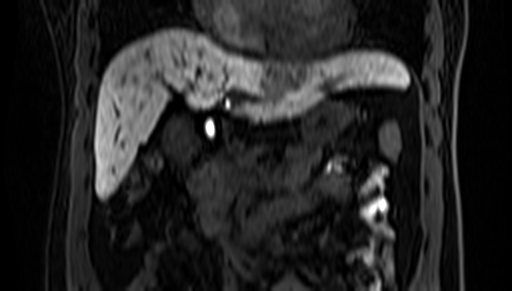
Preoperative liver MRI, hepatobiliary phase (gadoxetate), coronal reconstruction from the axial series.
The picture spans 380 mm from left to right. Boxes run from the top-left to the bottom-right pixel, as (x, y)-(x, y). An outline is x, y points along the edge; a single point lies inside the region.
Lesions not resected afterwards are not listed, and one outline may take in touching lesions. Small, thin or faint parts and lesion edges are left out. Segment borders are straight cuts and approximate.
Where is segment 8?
Outline (165, 28) (171, 29) (175, 45) (175, 84) (167, 86) (165, 103) (98, 104) (100, 86) (110, 61) (135, 40) (143, 40) (145, 36) (151, 36) (153, 32) (163, 32).
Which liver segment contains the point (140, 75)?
Segment 8.
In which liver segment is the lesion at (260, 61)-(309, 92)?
Segment 2.
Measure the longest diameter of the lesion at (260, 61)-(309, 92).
About 38 mm.
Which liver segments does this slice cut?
Segments 2, 3, 4, 5 and 8.
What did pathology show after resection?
Hepatocellular carcinoma.